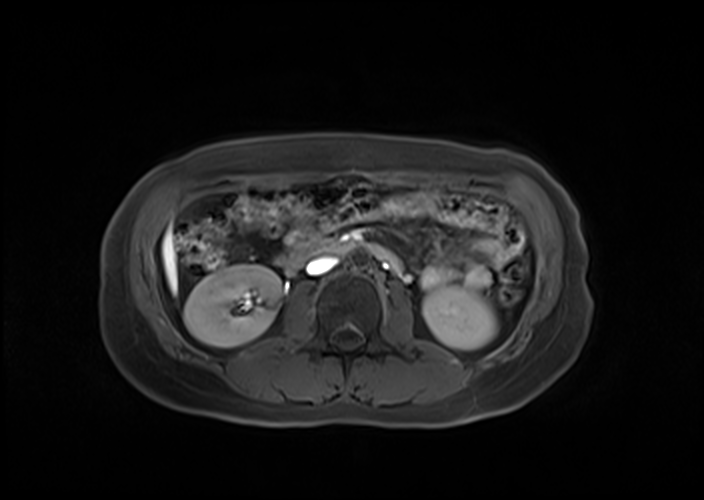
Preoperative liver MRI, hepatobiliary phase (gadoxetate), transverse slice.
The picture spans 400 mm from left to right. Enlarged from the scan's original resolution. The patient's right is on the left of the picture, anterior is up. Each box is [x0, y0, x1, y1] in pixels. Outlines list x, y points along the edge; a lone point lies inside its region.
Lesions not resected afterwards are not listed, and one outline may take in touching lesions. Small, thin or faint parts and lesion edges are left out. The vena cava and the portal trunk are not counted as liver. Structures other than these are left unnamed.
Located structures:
- Liver: [162, 224, 177, 295]
- Right back muscle group (paraspinal): [226, 354, 341, 403]
- Left back muscle group (paraspinal): [352, 356, 465, 403]
No resected lesion lies on this slice.